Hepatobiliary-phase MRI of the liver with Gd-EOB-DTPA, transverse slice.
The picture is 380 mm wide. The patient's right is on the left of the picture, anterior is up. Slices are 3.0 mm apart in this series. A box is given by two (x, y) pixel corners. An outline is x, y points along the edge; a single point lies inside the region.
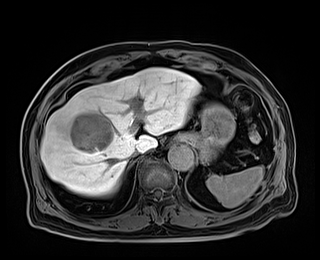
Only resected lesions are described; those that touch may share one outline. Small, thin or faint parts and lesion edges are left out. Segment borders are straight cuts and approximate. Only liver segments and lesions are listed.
Segment I occupies (135, 134)-(157, 152). Segment III lies at (138, 67)-(202, 135). Segment IV: outline (138, 72) (137, 106) (140, 125) (132, 138) (113, 124) (78, 91) (81, 91) (89, 86) (120, 80) (127, 76) (132, 76). Segment VII is seen at (44, 157)-(126, 197). Segment VIII: outline (77, 92) (79, 92) (121, 132) (134, 140) (135, 148) (129, 156) (48, 161) (42, 160) (40, 146) (46, 121) (56, 109). Liver lesion: (69, 111)-(114, 154), located in segment VIII, longest diameter 55 mm here, darker than the surrounding parenchyma.